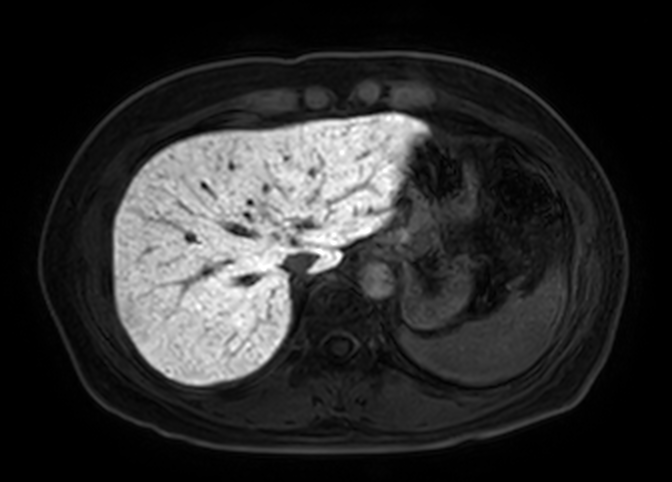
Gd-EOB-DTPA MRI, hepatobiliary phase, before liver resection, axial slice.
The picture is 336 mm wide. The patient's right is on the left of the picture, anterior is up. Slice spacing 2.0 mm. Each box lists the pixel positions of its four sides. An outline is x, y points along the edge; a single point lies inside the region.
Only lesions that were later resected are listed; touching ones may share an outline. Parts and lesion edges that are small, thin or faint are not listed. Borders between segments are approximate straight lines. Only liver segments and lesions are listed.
S1 occupies outline (298, 244) (319, 244) (320, 246) (329, 246) (330, 248) (339, 248) (341, 259) (337, 262) (337, 265) (317, 275) (308, 275) (306, 270) (314, 263) (314, 256) (307, 251) (296, 251) (292, 249). S2: outline (374, 114) (405, 114) (429, 126) (425, 135) (411, 142) (405, 179) (391, 204) (391, 213) (379, 227) (341, 247) (298, 243) (270, 130). S4 lies at outline (264, 130) (269, 130) (297, 240) (289, 247) (132, 183) (154, 156) (178, 142) (216, 132). S7 lies at outline (276, 268) (287, 276) (289, 323) (285, 335) (259, 367) (233, 379) (200, 385) (162, 373) (142, 355) (120, 315) (128, 308). S8 is seen at outline (130, 184) (197, 208) (233, 226) (242, 236) (259, 236) (289, 251) (275, 269) (120, 311) (114, 283) (114, 220).
No resected lesion lies on this slice.